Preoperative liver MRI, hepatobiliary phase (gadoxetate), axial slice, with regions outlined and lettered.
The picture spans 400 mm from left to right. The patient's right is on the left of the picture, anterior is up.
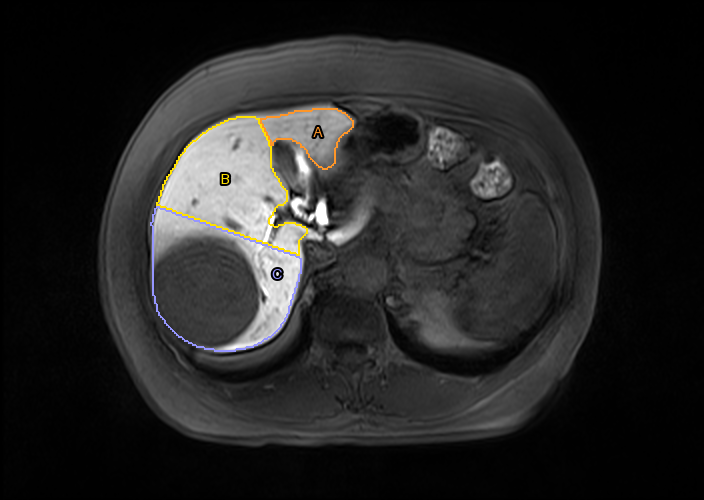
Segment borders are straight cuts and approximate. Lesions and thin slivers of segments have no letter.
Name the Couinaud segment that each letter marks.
A: S4
B: S5
C: S6